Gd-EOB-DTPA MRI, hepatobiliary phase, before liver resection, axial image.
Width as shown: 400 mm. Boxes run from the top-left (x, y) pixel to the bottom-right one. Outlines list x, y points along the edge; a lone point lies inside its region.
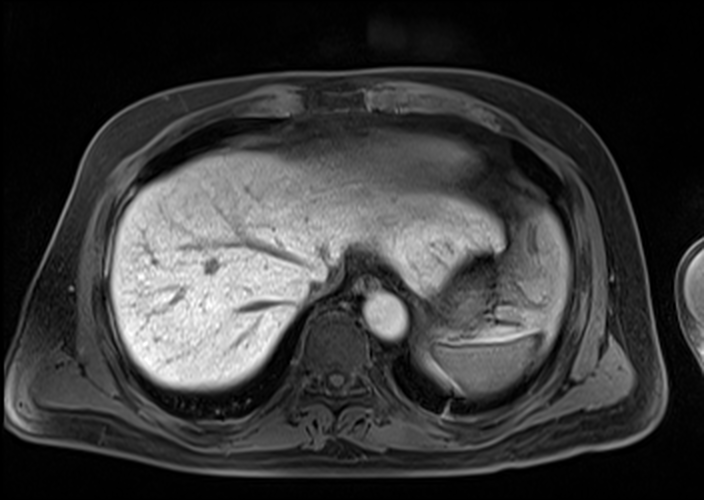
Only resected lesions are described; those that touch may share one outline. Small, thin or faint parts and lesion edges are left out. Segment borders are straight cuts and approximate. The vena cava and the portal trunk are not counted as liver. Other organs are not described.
Liver: outline 220,152 265,152 288,160 319,162 386,190 469,200 497,222 505,245 470,251 453,266 441,287 416,293 406,283 404,272 390,265 377,247 350,239 343,244 327,279 311,282 275,347 269,348 245,379 201,391 162,385 134,363 118,335 110,297 116,230 138,192. The spleen occupies outline 518,340 529,342 525,363 501,387 470,389 455,375 450,375 438,357 438,348 493,348 509,346 510,342.
No lesion that was later resected is cut by this slice.